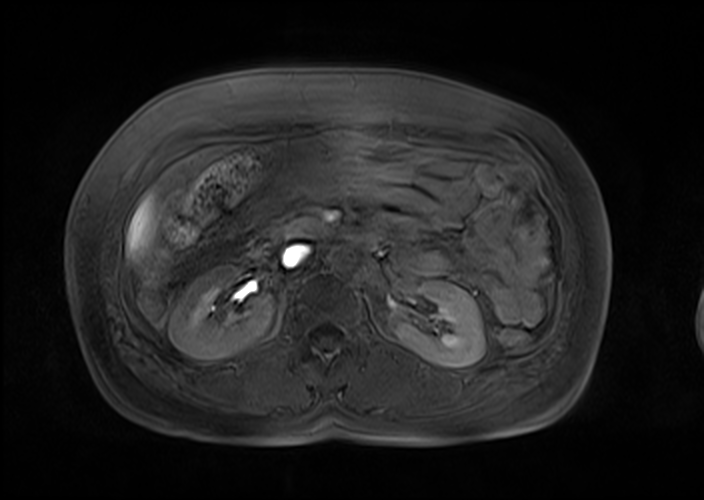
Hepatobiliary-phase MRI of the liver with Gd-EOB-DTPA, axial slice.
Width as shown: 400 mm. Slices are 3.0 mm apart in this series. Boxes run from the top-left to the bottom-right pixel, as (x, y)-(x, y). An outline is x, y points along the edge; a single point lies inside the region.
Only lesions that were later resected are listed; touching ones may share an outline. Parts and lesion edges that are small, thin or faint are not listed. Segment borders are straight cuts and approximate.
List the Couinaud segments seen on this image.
Segment VI.